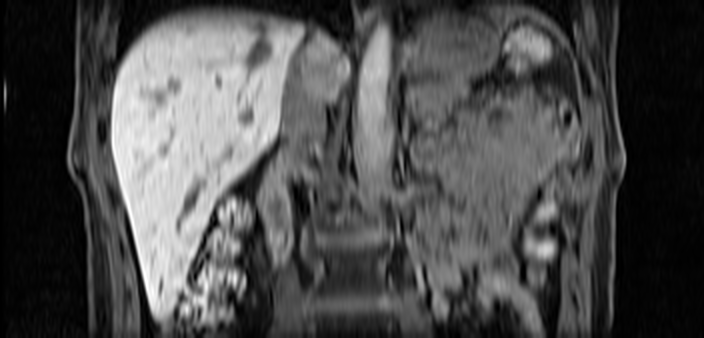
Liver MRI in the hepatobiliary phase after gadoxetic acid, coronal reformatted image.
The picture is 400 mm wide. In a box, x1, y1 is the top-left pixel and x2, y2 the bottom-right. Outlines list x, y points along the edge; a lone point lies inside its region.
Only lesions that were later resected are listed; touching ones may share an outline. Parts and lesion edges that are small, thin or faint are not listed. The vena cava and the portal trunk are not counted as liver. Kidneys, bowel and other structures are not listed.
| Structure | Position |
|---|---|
| liver | box x1=110 y1=11 x2=303 y2=321 and point (320, 77) |
| hepatic lesion | x1=298 y1=42 x2=343 y2=99; longest diameter 34 mm here; darker than the surrounding parenchyma |